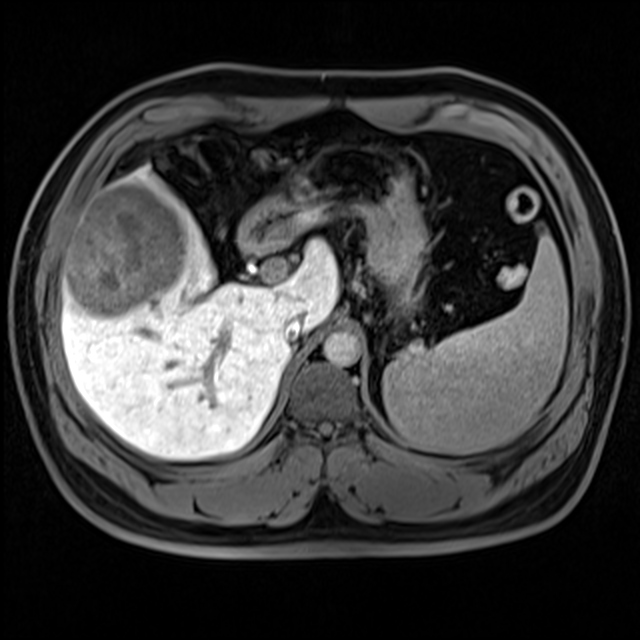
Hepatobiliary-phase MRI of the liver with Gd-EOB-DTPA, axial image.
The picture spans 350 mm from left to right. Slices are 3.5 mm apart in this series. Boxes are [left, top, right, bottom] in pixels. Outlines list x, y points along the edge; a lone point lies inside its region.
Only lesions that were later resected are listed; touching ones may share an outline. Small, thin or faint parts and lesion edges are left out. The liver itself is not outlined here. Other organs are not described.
The spleen occupies outline 544,236 553,240 561,264 565,349 555,383 541,407 499,445 432,449 410,439 388,413 386,370 396,362 417,362 452,336 487,326 521,304 526,284 536,271 538,244. Lesion: outline 134,178 139,178 168,206 173,206 185,224 189,255 183,279 155,303 142,305 121,319 90,319 83,311 74,317 68,309 74,298 64,277 64,256 70,236 92,198, measuring 84 mm on this slice.